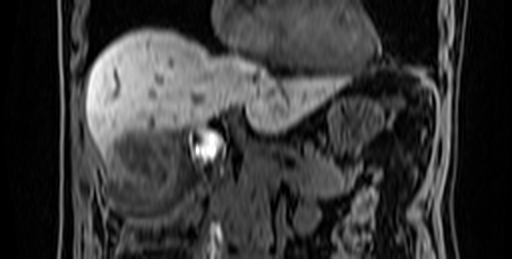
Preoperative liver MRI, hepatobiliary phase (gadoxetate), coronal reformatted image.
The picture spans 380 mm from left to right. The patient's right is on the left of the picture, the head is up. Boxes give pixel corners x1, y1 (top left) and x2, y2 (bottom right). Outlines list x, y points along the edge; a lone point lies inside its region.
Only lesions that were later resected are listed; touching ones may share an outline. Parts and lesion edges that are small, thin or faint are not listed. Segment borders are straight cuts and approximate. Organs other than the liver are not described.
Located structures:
- Segment II (left lateral section, superior): outline 239,60 245,61 247,65 265,65 275,81 298,81 311,73 348,73 351,79 348,84 341,84 316,109 244,108 242,104 228,104 234,95 238,79 236,61
- Segment III (left lateral section, inferior): outline 244,109 314,109 315,112 309,112 301,120 295,120 291,128 287,128 284,133 257,133 254,128 250,128 250,118
- Segment IV (left medial section): outline 205,56 239,57 235,61 237,79 233,95 227,104 213,106 214,109 224,109 225,112 209,112 205,128 194,128 192,86 200,83 206,71
- Segment V (right anterior section, inferior): outline 86,117 191,118 193,128 153,130 169,134 167,140 177,142 191,168 203,175 173,211 176,218 125,218 104,201 100,175 106,171 102,154 90,140
- Segment VIII (right anterior section, superior): outline 143,24 176,28 188,40 196,40 197,47 205,53 205,71 199,83 191,86 193,116 86,116 84,94 90,75 88,65 94,63 94,53 98,53 111,36 121,36
- Lesion: outline 125,125 146,125 161,134 177,154 183,154 175,167 183,199 173,211 176,218 127,218 116,213 106,195 100,193 104,189 100,175 106,172 106,146 122,136; located in segment V; longest diameter 79 mm here; darker than the surrounding parenchyma